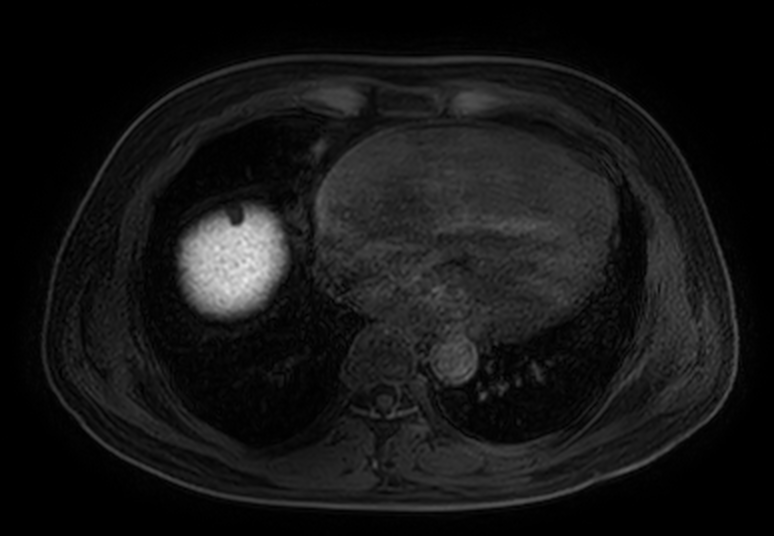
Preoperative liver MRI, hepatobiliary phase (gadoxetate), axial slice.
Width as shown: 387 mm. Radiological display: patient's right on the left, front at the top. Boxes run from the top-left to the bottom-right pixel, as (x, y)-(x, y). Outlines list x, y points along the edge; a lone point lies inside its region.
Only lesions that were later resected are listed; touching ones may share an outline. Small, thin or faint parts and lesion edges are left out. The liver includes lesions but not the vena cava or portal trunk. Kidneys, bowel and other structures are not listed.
Liver: outline (250, 200) (267, 204) (279, 218) (283, 232) (279, 281) (269, 299) (255, 309) (229, 315) (202, 311) (182, 281) (182, 246) (190, 232) (212, 212).
This slice passes through no resected lesion.